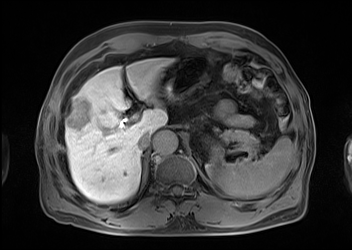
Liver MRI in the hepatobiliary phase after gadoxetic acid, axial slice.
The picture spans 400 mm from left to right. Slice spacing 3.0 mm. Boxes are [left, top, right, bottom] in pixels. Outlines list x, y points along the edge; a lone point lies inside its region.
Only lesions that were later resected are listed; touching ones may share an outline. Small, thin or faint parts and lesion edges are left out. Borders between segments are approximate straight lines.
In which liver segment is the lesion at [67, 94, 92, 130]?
S8.
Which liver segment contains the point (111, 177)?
S7.
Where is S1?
Outline 156,108 165,112 167,116 166,122 151,133 146,132 139,135 133,126 141,119 144,111.
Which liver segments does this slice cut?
S1, S3, S4, S7 and S8.
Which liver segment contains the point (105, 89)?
S4.
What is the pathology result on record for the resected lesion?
Hepatocellular carcinoma.